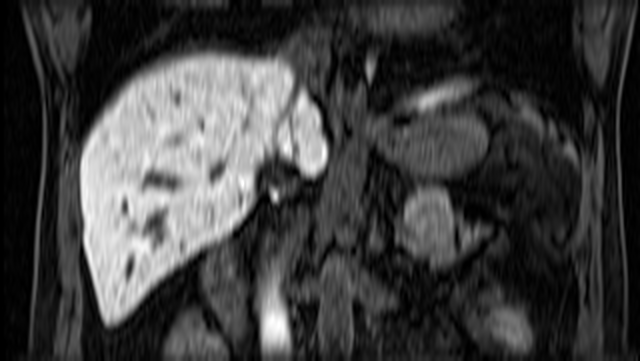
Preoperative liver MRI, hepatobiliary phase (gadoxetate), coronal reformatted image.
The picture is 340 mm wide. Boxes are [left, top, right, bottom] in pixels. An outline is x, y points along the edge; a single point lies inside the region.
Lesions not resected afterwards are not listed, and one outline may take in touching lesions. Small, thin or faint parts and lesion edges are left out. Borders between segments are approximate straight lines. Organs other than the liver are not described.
S1 is seen at outline 301,90 307,91 309,100 317,108 327,148 327,162 317,179 303,174 294,157 281,157 278,150 278,131 292,128 290,113. S2 occupies [410, 85, 463, 112]. S5 occupies [80, 158, 259, 326]. S8 is seen at [82, 51, 293, 157].